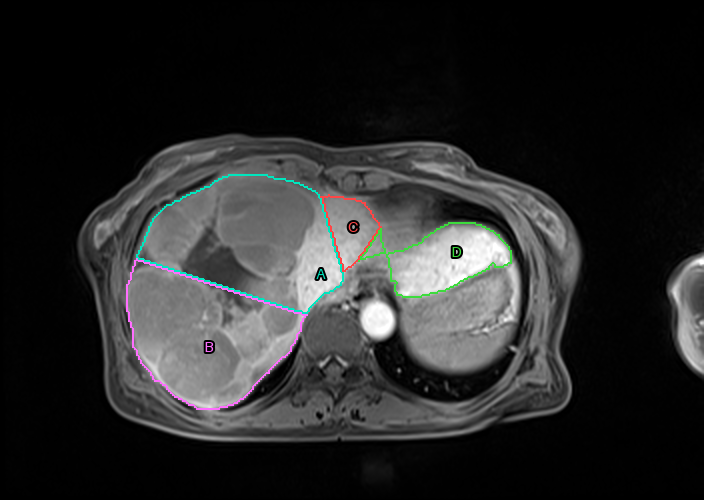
Gadoxetic acid (Gd-EOB-DTPA) enhanced liver MRI, hepatobiliary phase, axial image, with regions outlined and lettered.
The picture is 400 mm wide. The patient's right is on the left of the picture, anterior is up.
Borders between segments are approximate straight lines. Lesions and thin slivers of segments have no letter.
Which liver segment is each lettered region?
A: segment VIII
B: segment VII
C: segment IV
D: segment II